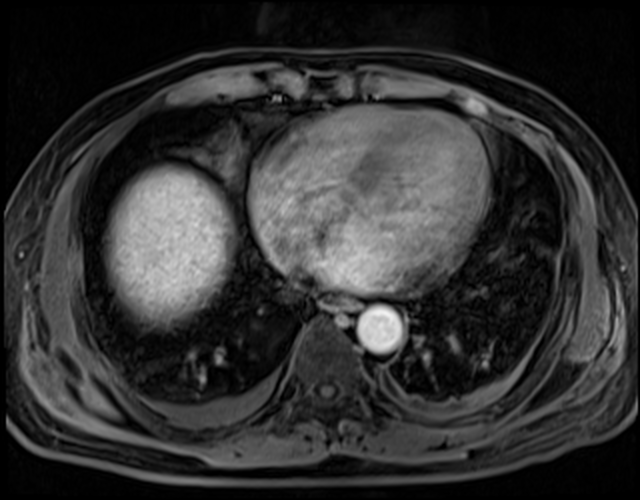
Gd-EOB-DTPA MRI, hepatobiliary phase, before liver resection, axial slice.
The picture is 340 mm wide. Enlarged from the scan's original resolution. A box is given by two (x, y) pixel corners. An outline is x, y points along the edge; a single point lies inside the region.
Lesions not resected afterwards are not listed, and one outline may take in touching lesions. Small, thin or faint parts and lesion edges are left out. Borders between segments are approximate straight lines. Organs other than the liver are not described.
{"segment IV": "outline (160, 170) (191, 174) (215, 196) (225, 218) (223, 237) (214, 235) (134, 187) (146, 176)", "segment VII": "(128, 290)-(203, 315)", "segment VIII": "outline (132, 188) (223, 240) (223, 263) (211, 285) (205, 289) (137, 293) (126, 293) (122, 289) (112, 265) (112, 228) (116, 212)"}